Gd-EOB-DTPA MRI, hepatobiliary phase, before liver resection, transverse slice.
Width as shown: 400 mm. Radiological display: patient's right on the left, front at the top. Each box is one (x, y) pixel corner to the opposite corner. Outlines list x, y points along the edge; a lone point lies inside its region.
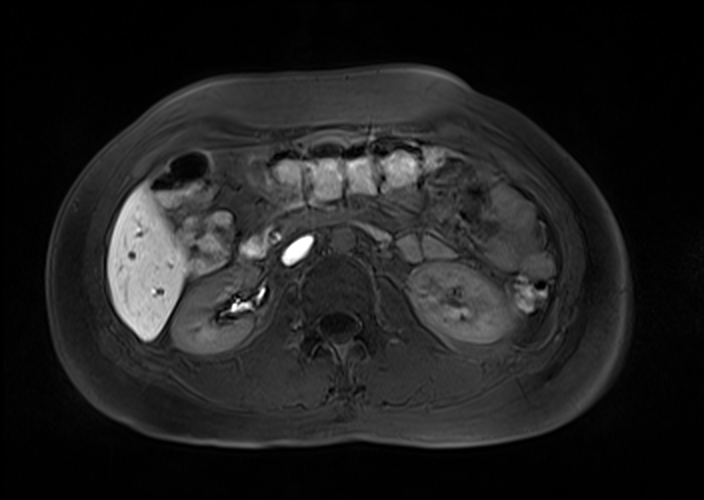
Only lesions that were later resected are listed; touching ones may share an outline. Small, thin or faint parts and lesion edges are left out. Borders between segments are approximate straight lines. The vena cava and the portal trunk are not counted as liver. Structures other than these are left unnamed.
{"liver": "(108, 182) to (183, 339)", "right paraspinal muscle group (erector spinae)": "(284, 378)", "left paraspinal muscle group (erector spinae)": "(407, 374)"}
This slice passes through no resected lesion.